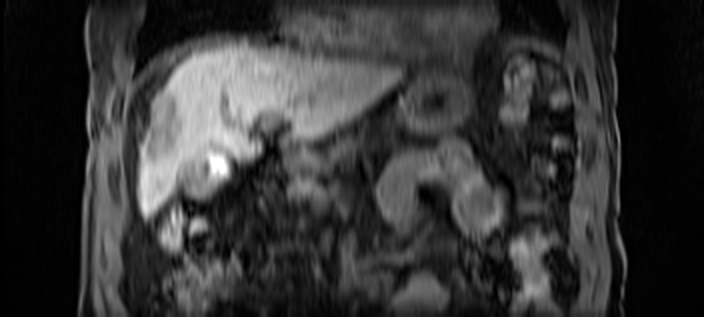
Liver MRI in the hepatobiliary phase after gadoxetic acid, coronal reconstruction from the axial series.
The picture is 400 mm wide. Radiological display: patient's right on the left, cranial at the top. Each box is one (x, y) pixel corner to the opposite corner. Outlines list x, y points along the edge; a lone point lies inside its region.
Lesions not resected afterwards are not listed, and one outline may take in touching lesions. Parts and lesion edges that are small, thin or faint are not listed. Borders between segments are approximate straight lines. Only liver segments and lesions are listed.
{"Couinaud segment II": "outline 320,58 344,58 346,63 392,63 401,72 395,83 364,110 302,110 320,88", "Couinaud segment III": "outline 297,111 359,111 359,114 351,115 340,126 331,126 320,136 295,136 290,117", "Couinaud segment IV": "outline 211,42 319,58 319,88 301,110 251,122 247,135 261,151 246,168 228,152 198,157 194,147 150,131 154,96", "Couinaud segment V": "outline 143,142 182,143 185,148 194,148 197,154 181,165 171,194 147,215 140,204 140,149", "hepatic lesion": "outline 155,95 176,95 181,101 179,109 185,112 183,135 180,142 161,152 159,157 144,157 146,138 154,120 152,101; lying in Couinaud segment IV; measuring 40 mm on this slice; hypointense relative to the liver"}